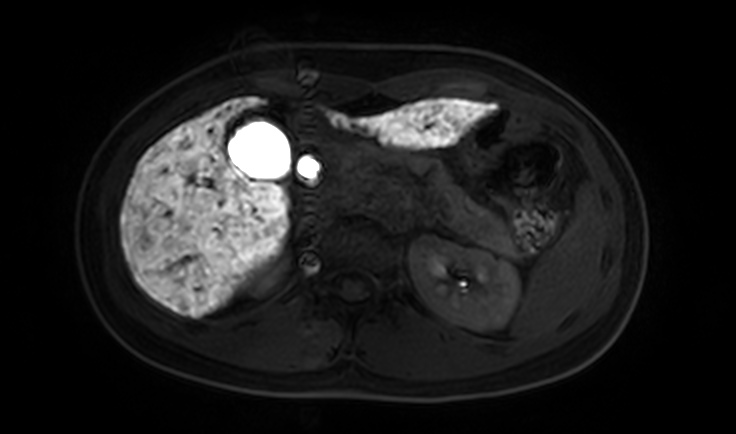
Gadoxetic acid (Gd-EOB-DTPA) enhanced liver MRI, hepatobiliary phase, axial image.
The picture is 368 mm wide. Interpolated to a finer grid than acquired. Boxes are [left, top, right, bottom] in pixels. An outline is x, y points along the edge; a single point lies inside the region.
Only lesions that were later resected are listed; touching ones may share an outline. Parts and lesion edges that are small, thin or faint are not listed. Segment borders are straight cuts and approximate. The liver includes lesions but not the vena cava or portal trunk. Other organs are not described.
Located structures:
- Liver: [118, 98, 285, 319] and [330, 100, 495, 151]
- Spleen: outline 582,186 591,186 597,192 597,211 601,216 601,253 589,289 553,325 533,335 520,335 514,329 514,320 524,307 526,290 542,262 574,223 578,209 576,192
No lesion that was later resected is cut by this slice.